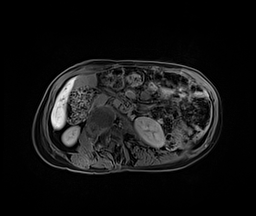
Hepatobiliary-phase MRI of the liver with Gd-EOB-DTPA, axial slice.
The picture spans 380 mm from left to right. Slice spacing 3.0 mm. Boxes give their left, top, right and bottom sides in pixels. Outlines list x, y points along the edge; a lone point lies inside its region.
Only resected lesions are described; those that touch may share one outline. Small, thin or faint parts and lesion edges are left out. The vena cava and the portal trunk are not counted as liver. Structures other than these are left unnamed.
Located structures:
- Liver: outline (72, 79) (73, 79) (72, 86) (71, 87) (71, 88) (67, 95) (67, 97) (66, 98) (65, 103) (64, 104) (64, 119) (63, 120) (63, 123) (60, 127) (55, 127) (53, 125) (53, 124) (52, 123) (52, 120) (51, 119) (52, 111) (53, 110) (55, 102) (57, 99) (58, 95) (62, 90) (62, 89) (66, 85) (66, 84)
- Paraspinal muscle group: outline (104, 152) (112, 155) (114, 165) (111, 169) (95, 166) (82, 169) (74, 165) (71, 161) (73, 154) (92, 154) (96, 158) (97, 155) (102, 158) and outline (122, 146) (124, 146) (124, 147) (126, 148) (127, 152) (129, 155) (129, 161) (127, 163) (126, 163) (126, 158) (124, 155) (124, 151) (122, 148) and outline (127, 142) (132, 145) (132, 149) (134, 147) (138, 147) (140, 150) (142, 148) (150, 149) (156, 159) (160, 156) (156, 152) (156, 148) (175, 153) (177, 158) (166, 163) (135, 166) (137, 159) (131, 153)